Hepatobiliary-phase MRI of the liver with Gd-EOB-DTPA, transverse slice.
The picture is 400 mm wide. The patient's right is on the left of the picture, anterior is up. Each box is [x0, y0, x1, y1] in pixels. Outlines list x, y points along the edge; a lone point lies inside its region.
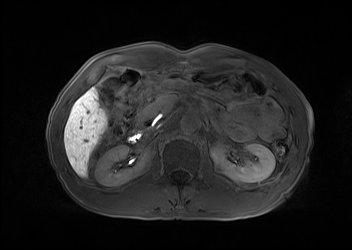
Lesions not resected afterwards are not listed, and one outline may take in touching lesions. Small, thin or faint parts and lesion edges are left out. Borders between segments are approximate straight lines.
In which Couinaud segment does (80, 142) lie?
Segment VI (right posterior section, inferior).
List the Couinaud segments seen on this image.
Segments V and VI.
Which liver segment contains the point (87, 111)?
Segment V (right anterior section, inferior).
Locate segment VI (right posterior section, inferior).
Outline 68,118 101,134 101,137 88,160 87,177 81,177 76,172 71,166 65,151 64,131.
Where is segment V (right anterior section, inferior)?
Outline 94,86 98,87 100,104 107,116 107,128 102,134 69,118 69,114 74,103.